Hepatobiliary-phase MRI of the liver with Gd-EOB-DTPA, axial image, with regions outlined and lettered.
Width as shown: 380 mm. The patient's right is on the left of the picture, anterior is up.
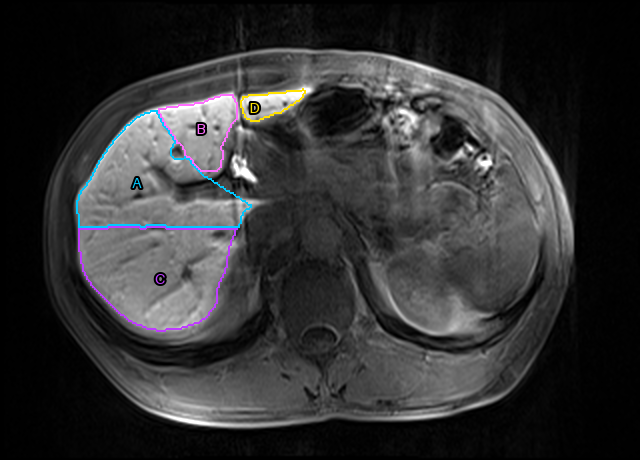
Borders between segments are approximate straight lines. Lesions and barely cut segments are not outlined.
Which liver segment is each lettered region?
A: segment 5
B: segment 4
C: segment 6
D: segment 3